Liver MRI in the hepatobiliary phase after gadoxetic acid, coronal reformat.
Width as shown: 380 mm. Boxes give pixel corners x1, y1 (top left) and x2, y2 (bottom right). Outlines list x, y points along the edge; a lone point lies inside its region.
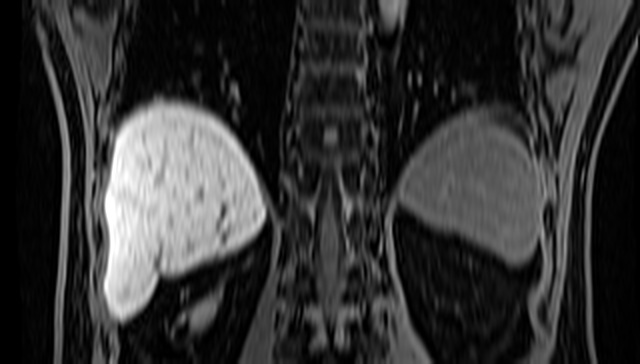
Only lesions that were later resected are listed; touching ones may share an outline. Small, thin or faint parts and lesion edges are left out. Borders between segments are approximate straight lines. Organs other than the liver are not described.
Findings:
- Segment VI: outline 106,207 262,207 265,216 255,236 236,252 225,252 222,257 197,262 186,272 159,272 143,307 131,312 129,317 116,317 114,312 110,312 104,291 110,256
- Segment VII: outline 153,101 178,101 181,106 196,106 226,126 253,168 261,206 106,206 116,142 124,122
No lesion that was later resected is cut by this slice.